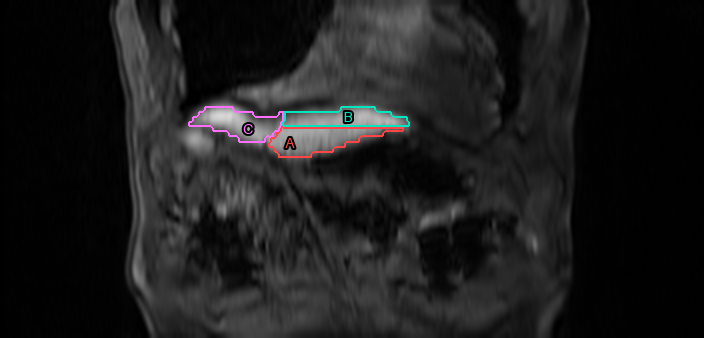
Liver MRI in the hepatobiliary phase after gadoxetic acid, coronal reformatted image, with regions outlined and lettered.
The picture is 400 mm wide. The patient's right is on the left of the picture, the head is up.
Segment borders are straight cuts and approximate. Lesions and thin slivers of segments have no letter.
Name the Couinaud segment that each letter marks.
A: S3
B: S2
C: S4